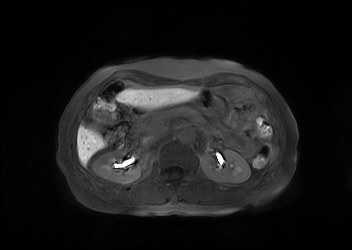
Preoperative liver MRI, hepatobiliary phase (gadoxetate), axial image.
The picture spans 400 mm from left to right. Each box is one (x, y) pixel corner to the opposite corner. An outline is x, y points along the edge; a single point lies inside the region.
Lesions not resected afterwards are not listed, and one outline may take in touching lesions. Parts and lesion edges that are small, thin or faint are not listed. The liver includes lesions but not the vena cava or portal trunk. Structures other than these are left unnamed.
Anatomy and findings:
- Liver: outline 80,127 97,134 101,138 103,143 103,145 94,151 84,163 79,156 79,149 77,143 78,131 and outline 167,88 191,90 196,93 188,100 154,107 134,105 116,99 117,94 127,89
- Right paraspinal musculature: (151, 194)
- Left paraspinal musculature: (199, 192)
No resected lesion lies on this slice.